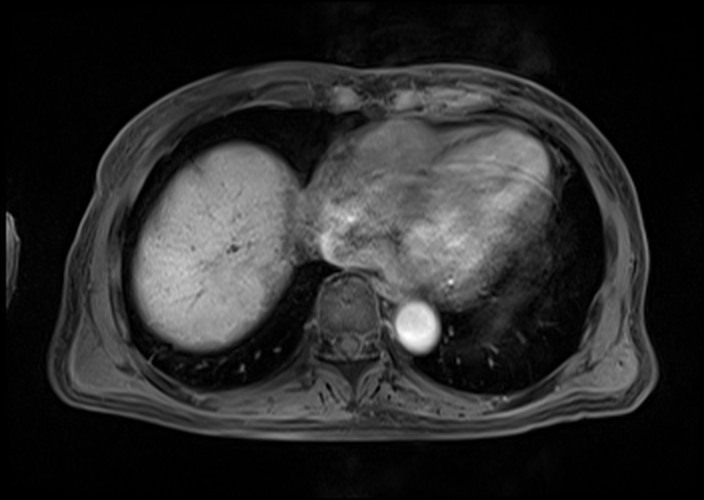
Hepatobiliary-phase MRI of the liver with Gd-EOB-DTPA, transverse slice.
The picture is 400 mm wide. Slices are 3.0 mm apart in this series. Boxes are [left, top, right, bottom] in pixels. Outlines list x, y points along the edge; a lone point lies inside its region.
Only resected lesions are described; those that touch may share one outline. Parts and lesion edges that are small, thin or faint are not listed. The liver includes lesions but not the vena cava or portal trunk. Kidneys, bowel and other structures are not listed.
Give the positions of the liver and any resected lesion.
The liver lies at [134, 144, 295, 349].
This slice passes through no resected lesion.